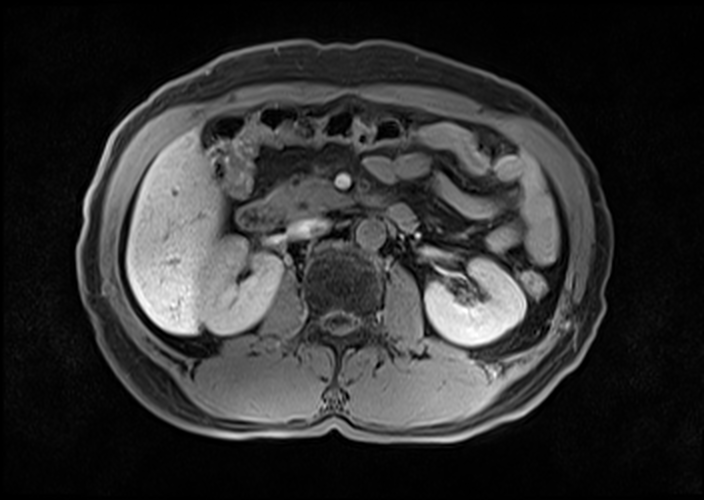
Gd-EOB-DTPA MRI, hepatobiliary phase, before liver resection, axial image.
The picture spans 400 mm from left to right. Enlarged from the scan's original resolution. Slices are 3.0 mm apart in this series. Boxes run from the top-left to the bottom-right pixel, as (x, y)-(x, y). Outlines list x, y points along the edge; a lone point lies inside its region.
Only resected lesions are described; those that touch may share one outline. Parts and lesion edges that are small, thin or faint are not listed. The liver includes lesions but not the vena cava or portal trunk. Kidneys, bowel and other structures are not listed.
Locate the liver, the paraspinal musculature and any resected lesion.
Liver: (126, 126)-(219, 333). The right paraspinal musculature occupies (194, 348)-(329, 417). The left paraspinal musculature occupies (344, 350)-(485, 423).
No lesion that was later resected is cut by this slice.